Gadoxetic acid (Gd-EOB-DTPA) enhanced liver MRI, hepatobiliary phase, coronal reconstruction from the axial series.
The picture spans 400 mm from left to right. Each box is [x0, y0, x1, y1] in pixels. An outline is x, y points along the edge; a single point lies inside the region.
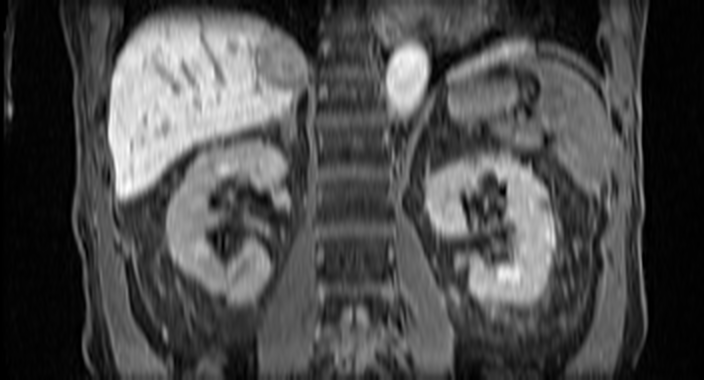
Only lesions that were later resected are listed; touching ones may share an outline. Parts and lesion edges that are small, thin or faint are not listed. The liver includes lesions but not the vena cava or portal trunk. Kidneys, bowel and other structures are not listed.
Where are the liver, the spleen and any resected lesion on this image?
The liver occupies box [106, 5, 307, 200] and point (474, 65). Spleen: outline 511,63 566,63 591,85 607,122 607,156 594,189 579,184 564,162 556,128 544,114 540,75 535,68 511,68. The focal liver lesion occupies [254, 32, 307, 94], longest diameter 39 mm here, hypointense to the surrounding liver.